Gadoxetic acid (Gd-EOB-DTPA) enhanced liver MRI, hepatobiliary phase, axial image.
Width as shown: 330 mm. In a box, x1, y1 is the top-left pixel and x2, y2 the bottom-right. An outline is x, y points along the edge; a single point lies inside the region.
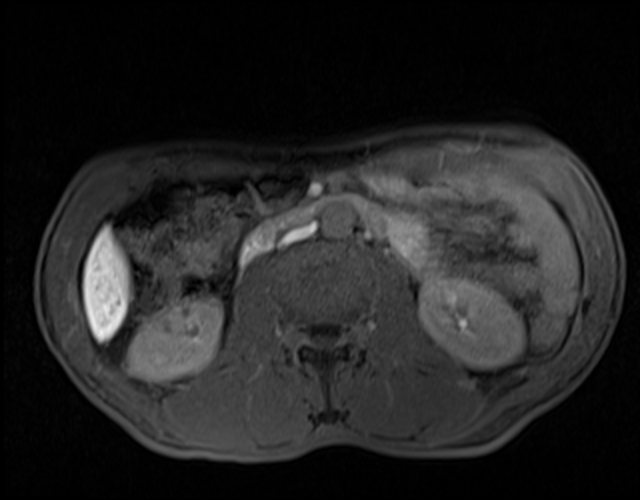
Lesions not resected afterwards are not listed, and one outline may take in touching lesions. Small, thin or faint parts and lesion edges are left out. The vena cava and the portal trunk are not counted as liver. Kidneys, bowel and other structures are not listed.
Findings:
- Liver: x1=84 y1=224 x2=133 y2=343
- Right back muscle group (paraspinal): (274, 406)
- Left back muscle group (paraspinal): (396, 404)
This slice passes through no resected lesion.